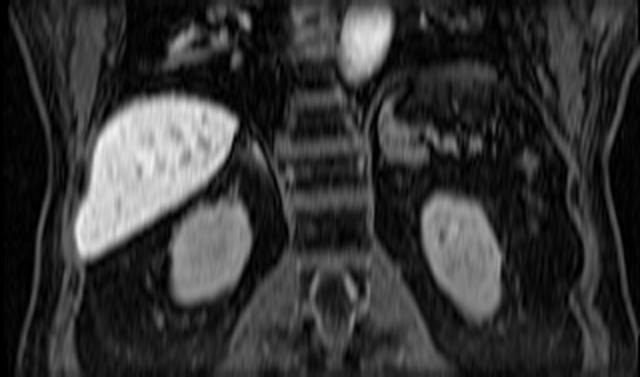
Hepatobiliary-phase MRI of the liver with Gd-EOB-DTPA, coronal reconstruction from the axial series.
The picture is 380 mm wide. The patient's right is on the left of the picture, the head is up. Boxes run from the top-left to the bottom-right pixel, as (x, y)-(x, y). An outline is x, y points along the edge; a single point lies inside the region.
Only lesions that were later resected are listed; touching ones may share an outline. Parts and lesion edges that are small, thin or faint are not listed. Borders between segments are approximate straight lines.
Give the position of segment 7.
Outline (141, 100) (206, 100) (209, 106) (222, 106) (225, 112) (234, 112) (237, 122) (228, 153) (96, 152) (100, 145) (98, 136) (112, 130) (131, 112) (138, 112).
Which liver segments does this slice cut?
Segments 6, 7 and 8.
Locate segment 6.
Outline (95, 153) (226, 153) (227, 157) (223, 169) (217, 172) (209, 187) (203, 187) (176, 211) (167, 211) (150, 229) (141, 229) (122, 246) (113, 246) (102, 258) (85, 258) (78, 251) (74, 225) (90, 187) (88, 178).
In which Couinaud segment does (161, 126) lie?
Segment 7.